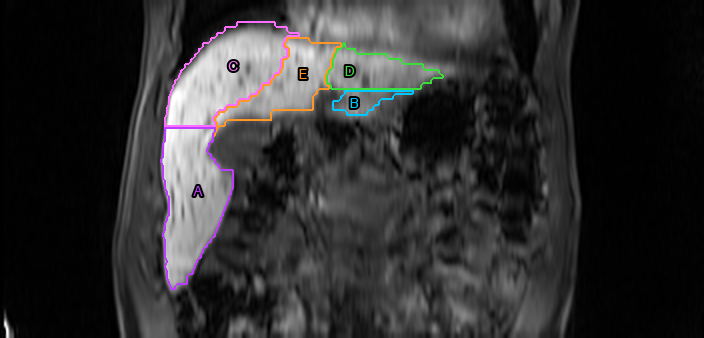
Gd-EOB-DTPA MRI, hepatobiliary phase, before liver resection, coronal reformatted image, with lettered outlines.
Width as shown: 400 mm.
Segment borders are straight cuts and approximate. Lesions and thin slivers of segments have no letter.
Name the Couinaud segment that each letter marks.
A: S5
B: S3
C: S8
D: S2
E: S4